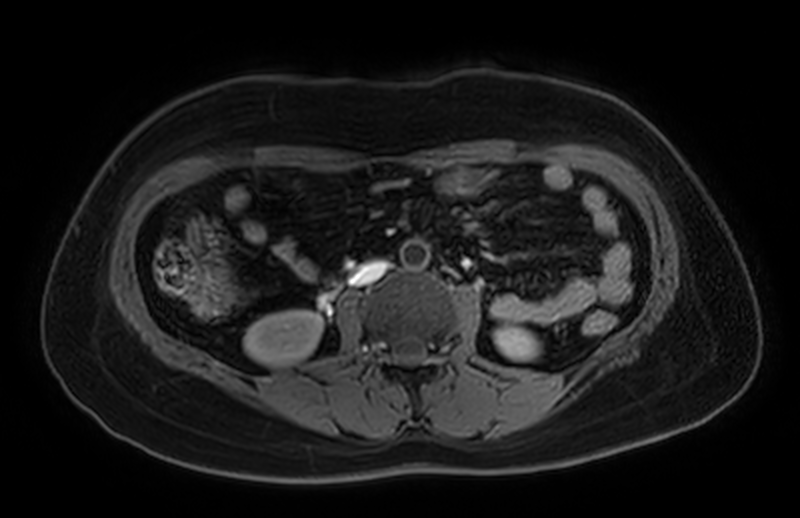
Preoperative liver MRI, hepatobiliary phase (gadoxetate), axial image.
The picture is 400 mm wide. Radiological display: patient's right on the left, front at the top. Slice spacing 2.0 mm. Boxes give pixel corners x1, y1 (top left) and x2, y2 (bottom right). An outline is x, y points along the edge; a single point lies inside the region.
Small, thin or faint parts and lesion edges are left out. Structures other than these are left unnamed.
The right paraspinal muscle group occupies x1=256 y1=368 x2=409 y2=437. The left paraspinal muscle group occupies x1=420 y1=374 x2=563 y2=437.